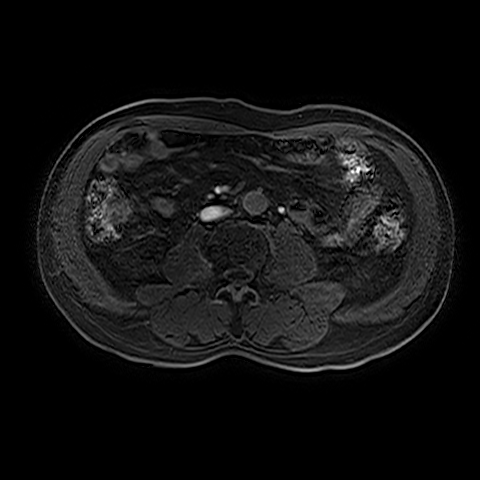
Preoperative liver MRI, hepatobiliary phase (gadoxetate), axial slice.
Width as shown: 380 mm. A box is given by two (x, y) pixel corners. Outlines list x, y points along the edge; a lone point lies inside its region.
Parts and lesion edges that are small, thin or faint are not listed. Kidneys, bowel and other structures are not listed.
The right paraspinal muscle group (erector spinae) is seen at (150, 290)-(233, 344). The left paraspinal muscle group (erector spinae) lies at (242, 295)-(326, 349).